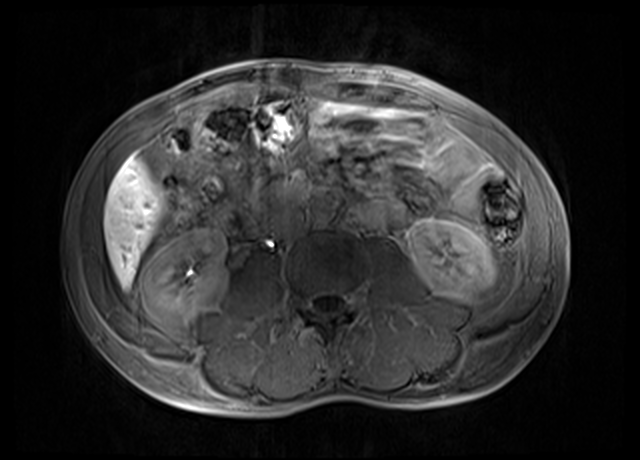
Preoperative liver MRI, hepatobiliary phase (gadoxetate), axial slice.
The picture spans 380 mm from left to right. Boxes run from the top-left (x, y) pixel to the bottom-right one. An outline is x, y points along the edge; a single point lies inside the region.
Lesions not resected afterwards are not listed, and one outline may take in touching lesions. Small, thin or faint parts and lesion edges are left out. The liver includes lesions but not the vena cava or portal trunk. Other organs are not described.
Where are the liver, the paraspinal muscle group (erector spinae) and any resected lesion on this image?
The liver occupies (104, 158) to (157, 287). The right paraspinal muscle group (erector spinae) is seen at (192, 332) to (317, 397). The left paraspinal muscle group (erector spinae) occupies (340, 326) to (457, 389).